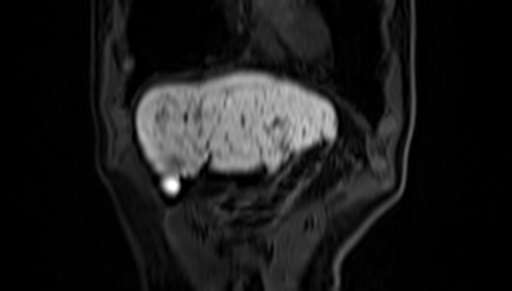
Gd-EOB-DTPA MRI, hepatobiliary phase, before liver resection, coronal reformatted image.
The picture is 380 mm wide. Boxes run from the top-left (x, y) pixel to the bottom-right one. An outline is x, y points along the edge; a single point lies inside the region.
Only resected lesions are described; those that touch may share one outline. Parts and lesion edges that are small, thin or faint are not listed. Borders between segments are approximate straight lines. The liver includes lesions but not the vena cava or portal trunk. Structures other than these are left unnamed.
{"liver": "(136, 73) to (335, 173)"}
No lesion that was later resected is cut by this slice.